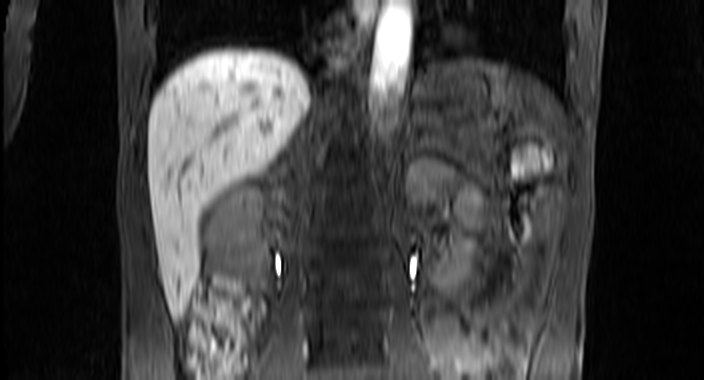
Gd-EOB-DTPA MRI, hepatobiliary phase, before liver resection, coronal reformat.
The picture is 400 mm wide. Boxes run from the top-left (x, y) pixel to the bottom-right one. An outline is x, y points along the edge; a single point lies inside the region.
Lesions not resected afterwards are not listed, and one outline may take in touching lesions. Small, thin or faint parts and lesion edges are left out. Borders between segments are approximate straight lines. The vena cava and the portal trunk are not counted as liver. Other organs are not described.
{"liver": "outline 216,48 259,48 261,53 274,53 297,69 307,98 275,162 268,163 264,173 255,173 248,184 233,184 217,194 215,204 201,212 199,283 191,291 183,320 173,321 162,288 152,225 148,117 154,96 174,69 203,53 214,53", "spleen": "outline 525,84 530,84 533,90 540,90 547,100 557,101 553,109 561,112 557,120 565,128 564,131 545,131 540,122 534,120 534,117 526,109 528,96 518,93 519,90 524,88"}
No lesion that was later resected is cut by this slice.